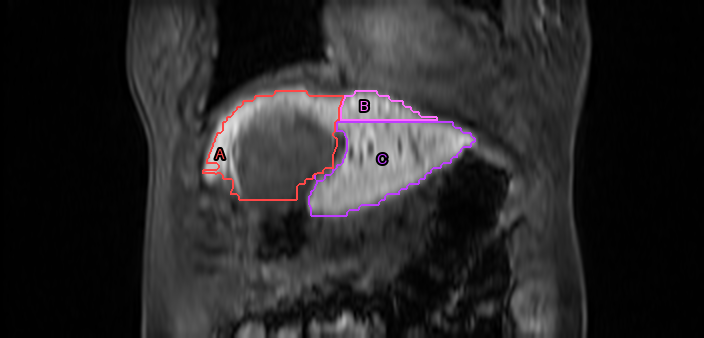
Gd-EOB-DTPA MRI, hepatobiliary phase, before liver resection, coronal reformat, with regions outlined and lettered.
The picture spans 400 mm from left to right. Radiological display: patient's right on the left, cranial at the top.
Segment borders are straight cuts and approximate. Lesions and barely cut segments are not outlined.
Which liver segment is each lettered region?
A: segment IV
B: segment II
C: segment III